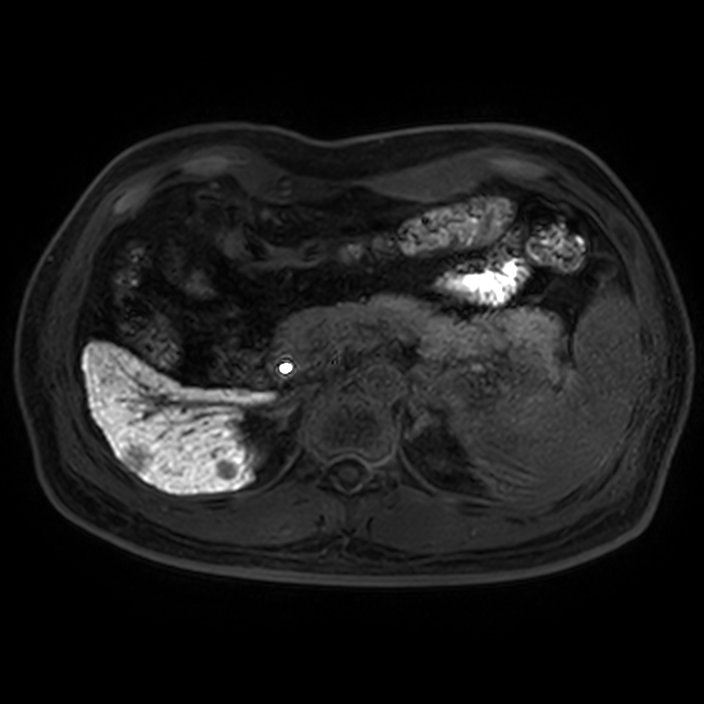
Gadoxetic acid (Gd-EOB-DTPA) enhanced liver MRI, hepatobiliary phase, axial slice.
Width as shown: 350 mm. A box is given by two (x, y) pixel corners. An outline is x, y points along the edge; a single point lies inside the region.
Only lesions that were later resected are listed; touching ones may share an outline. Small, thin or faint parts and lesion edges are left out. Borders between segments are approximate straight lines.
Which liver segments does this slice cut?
Segments 5 and 6.
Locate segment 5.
Outline (90, 344) (107, 344) (129, 354) (172, 386) (208, 392) (255, 388) (273, 401) (260, 399) (250, 403) (235, 425) (120, 459) (90, 407) (82, 367) (84, 352).
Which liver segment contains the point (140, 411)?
Segment 5.
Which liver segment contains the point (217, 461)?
Segment 6.